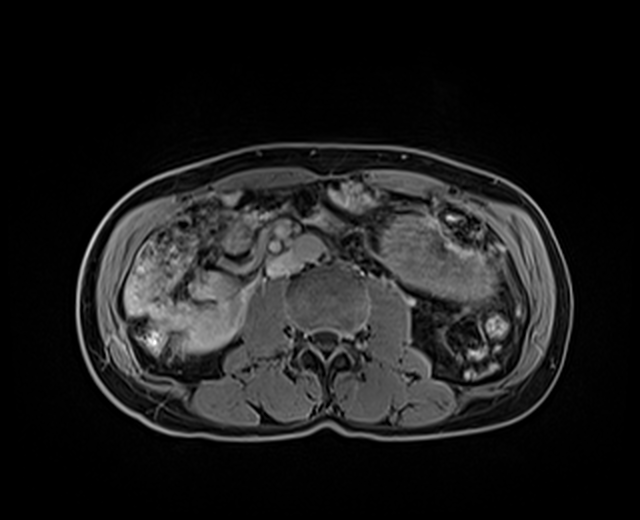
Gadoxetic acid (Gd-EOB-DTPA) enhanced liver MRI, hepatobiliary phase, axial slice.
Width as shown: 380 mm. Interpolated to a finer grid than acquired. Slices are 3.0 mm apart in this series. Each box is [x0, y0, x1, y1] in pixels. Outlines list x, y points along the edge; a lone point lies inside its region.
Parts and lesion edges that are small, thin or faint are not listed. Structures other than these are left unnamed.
The right paraspinal muscle group (erector spinae) is seen at [196, 364, 321, 425]. The left paraspinal muscle group (erector spinae) lies at [334, 366, 453, 425].